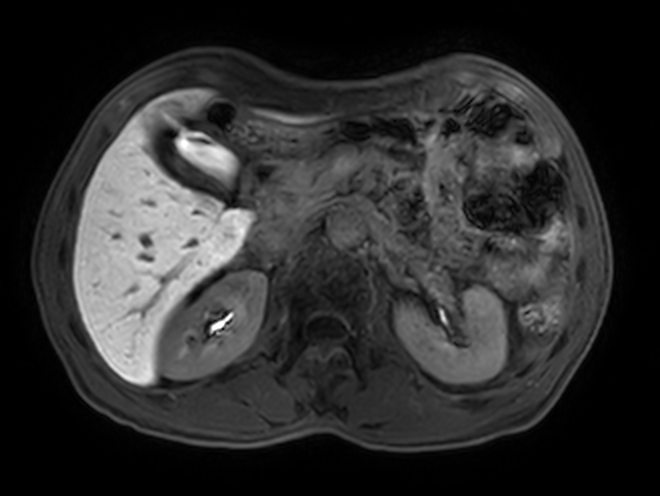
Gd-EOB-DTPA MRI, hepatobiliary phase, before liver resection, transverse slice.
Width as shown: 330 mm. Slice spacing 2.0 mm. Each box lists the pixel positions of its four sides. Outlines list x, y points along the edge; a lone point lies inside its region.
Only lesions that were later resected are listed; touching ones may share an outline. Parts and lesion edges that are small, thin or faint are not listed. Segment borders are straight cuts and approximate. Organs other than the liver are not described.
S5 is seen at outline (134, 118) (145, 122) (147, 153) (170, 180) (215, 200) (222, 210) (247, 214) (249, 223) (235, 251) (74, 261) (86, 190) (102, 156). S6 is seen at outline (230, 252) (235, 253) (196, 281) (167, 312) (155, 338) (151, 381) (134, 383) (108, 365) (90, 337) (78, 307) (74, 262).
This slice passes through no resected lesion.